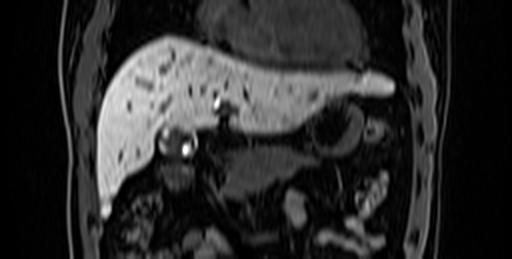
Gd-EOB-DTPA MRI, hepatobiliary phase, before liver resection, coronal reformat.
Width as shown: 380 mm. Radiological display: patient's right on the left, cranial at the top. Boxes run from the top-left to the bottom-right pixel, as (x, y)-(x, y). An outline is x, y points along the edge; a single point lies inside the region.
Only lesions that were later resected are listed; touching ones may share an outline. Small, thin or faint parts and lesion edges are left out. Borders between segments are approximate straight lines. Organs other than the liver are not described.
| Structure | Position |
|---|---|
| segment II (left lateral section, superior) | outline (226, 53) (241, 65) (285, 69) (286, 72) (295, 69) (297, 73) (330, 73) (332, 69) (347, 69) (349, 73) (360, 73) (362, 69) (373, 69) (375, 73) (392, 77) (397, 87) (390, 96) (343, 92) (318, 109) (226, 108) |
| segment III (left lateral section, inferior) | outline (237, 109) (316, 109) (317, 112) (313, 112) (307, 118) (307, 124) (303, 124) (301, 128) (293, 128) (290, 133) (237, 133) (230, 124) (230, 114) (235, 113) |
| segment IV (left medial section) | outline (177, 36) (186, 36) (197, 45) (209, 45) (211, 49) (219, 49) (221, 53) (225, 53) (225, 108) (215, 110) (221, 120) (213, 128) (200, 128) (198, 124) (178, 124) (180, 102) |
| segment V (right anterior section, inferior) | outline (98, 146) (155, 146) (151, 150) (151, 160) (134, 173) (129, 173) (123, 179) (121, 189) (115, 197) (107, 199) (113, 203) (109, 207) (110, 222) (100, 213) (98, 205) (102, 201) (96, 180) (100, 172) |
| segment VIII (right anterior section, superior) | outline (155, 36) (174, 36) (177, 41) (177, 124) (159, 124) (159, 132) (153, 138) (155, 145) (98, 145) (98, 110) (108, 82) (116, 69) (128, 59) (130, 53) (134, 53) (140, 45) (148, 45) |
No lesion that was later resected is cut by this slice.